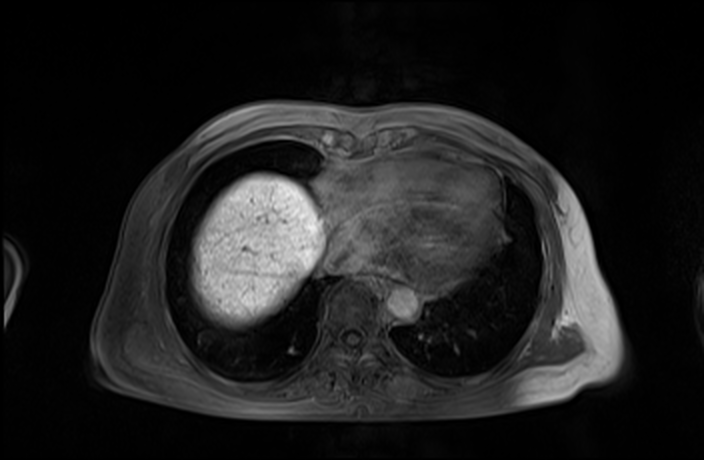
Hepatobiliary-phase MRI of the liver with Gd-EOB-DTPA, transverse slice.
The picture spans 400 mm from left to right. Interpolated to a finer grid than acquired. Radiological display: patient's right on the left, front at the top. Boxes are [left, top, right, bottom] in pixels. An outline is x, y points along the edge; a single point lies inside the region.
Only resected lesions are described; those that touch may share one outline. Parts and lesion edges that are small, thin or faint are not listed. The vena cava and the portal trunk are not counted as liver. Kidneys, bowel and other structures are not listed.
The liver is seen at [198, 174, 321, 319].
No resected lesion lies on this slice.